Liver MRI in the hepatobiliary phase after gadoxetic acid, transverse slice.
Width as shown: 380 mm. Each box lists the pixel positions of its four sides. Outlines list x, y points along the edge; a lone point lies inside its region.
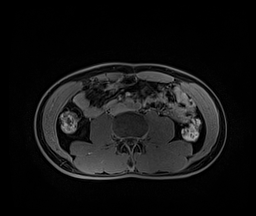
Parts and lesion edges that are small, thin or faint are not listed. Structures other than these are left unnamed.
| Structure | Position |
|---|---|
| right paraspinal muscle group | left=74, top=148, right=127, bottom=173 |
| left paraspinal muscle group | left=135, top=147, right=186, bottom=172 |